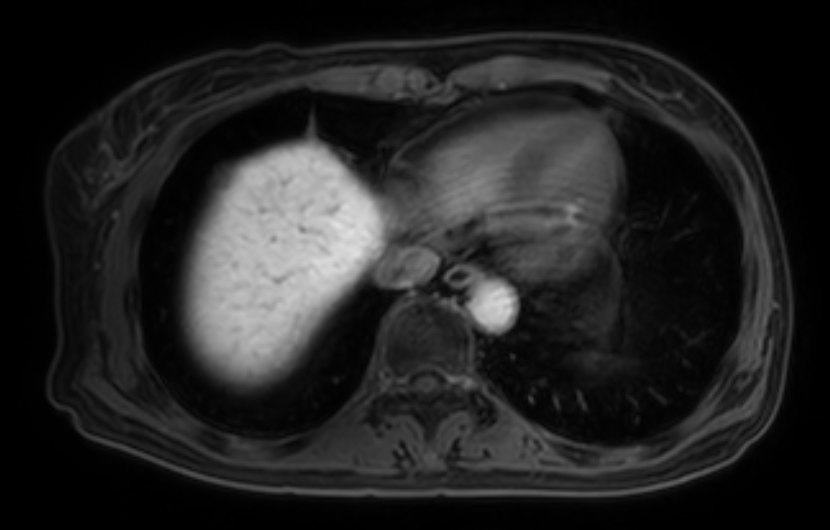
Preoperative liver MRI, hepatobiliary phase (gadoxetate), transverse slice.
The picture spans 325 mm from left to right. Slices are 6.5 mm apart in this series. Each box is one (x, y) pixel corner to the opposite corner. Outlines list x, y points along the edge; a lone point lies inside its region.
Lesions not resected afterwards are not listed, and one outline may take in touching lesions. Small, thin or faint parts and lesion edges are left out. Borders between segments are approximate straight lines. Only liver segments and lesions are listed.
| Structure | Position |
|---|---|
| Couinaud segment IV | (309, 173) |
| Couinaud segment VII | (248, 331) |
| Couinaud segment VIII | (257, 232) |
No lesion that was later resected is cut by this slice.